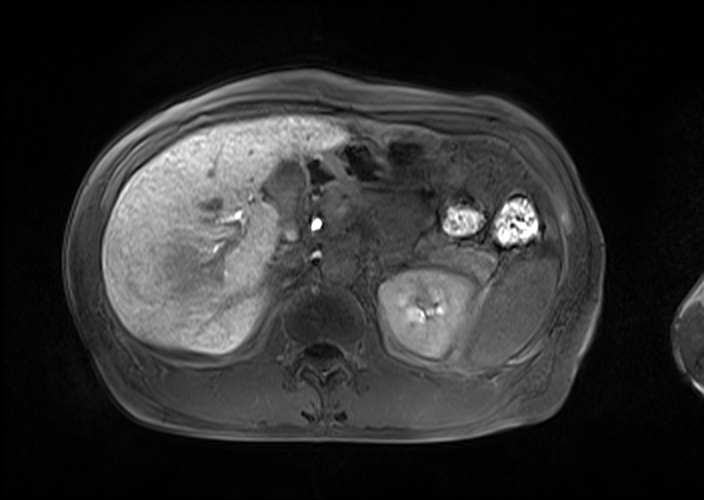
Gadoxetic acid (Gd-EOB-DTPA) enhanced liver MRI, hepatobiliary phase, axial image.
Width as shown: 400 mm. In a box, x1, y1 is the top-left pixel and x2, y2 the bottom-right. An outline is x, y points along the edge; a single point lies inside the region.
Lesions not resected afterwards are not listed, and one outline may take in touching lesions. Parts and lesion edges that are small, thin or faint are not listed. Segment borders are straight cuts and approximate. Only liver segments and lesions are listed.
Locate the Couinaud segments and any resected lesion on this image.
S4 is seen at outline 280,114 321,116 343,128 345,135 327,149 314,147 305,153 292,153 291,151 278,151 276,153 274,148 256,131 250,120 255,120 260,116 279,116. S5 is seen at outline 238,120 247,120 279,156 273,171 261,184 259,194 279,216 277,233 262,233 142,169 178,140 198,130. S6: outline 140,168 238,222 262,234 271,234 267,265 257,286 261,292 259,317 237,347 223,353 176,353 163,345 142,341 116,315 102,275 102,246 108,218 120,190.